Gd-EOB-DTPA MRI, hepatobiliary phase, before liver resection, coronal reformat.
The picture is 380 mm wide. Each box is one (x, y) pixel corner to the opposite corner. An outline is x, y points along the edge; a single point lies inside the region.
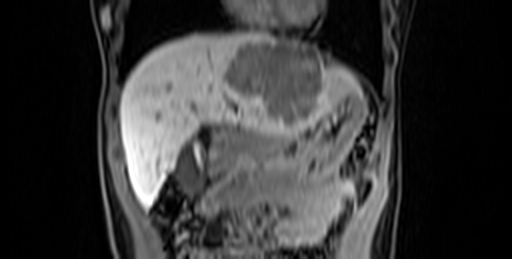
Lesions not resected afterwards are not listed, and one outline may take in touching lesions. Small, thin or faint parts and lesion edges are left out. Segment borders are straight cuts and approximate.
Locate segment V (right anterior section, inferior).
(120, 105) to (195, 205).
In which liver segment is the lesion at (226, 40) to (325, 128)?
Segment II, partly also segment III.
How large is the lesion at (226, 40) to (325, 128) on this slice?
About 76 mm.
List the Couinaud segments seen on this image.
Segments II, III, IV, V and VIII.
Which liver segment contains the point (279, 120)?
Segment III (left lateral section, inferior).